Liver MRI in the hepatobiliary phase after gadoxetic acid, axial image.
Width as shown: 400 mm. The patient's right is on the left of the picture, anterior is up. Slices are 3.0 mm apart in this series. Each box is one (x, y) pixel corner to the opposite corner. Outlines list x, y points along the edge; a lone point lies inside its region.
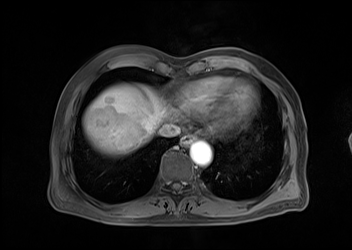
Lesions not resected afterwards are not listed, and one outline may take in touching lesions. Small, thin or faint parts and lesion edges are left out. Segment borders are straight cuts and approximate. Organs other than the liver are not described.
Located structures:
- Segment IV: outline 125,83 135,83 148,86 158,94 164,104 162,121 115,85
- Segment VIII: outline 111,86 117,87 161,121 145,142 137,146 132,151 117,155 105,154 97,150 87,139 82,128 83,116 90,103 95,99 100,92
- Focal liver lesion: outline 106,106 112,106 118,112 129,114 144,126 146,134 140,145 132,150 107,152 99,149 87,139 86,133 82,128 84,118 93,109 and outline 112,96 114,96 114,97 116,100 112,104 110,104 109,103 107,103 106,102 104,102 103,101 103,99 105,97 111,97; located in segment VIII; longest diameter 75 mm here (largest piece)